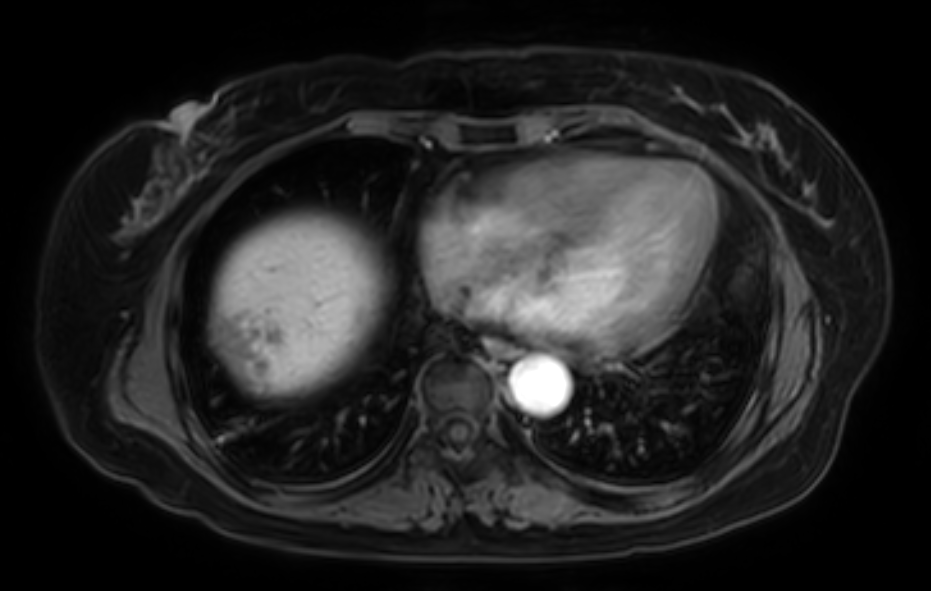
Gadoxetic acid (Gd-EOB-DTPA) enhanced liver MRI, hepatobiliary phase, transverse slice.
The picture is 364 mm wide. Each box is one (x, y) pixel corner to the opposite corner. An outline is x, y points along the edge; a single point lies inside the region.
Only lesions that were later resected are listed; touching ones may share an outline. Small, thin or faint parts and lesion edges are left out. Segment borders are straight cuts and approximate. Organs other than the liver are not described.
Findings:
- Segment IV (left medial section): outline 293,210 331,210 370,228 391,258 392,295 232,241 246,229
- Segment VII (right posterior section, superior): outline 366,343 359,357 336,381 313,391 255,397 247,394 228,371
- Segment VIII (right anterior section, superior): outline 231,242 391,297 376,332 365,343 227,370 205,342 204,316 215,265
- Hepatic lesion: outline 244,311 274,311 287,323 285,337 273,360 273,382 259,396 232,374 211,347 208,334 213,317 226,320; located in segment VIII, extending into segment VII; 36 mm across on this slice